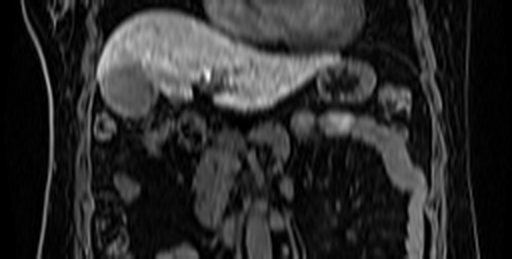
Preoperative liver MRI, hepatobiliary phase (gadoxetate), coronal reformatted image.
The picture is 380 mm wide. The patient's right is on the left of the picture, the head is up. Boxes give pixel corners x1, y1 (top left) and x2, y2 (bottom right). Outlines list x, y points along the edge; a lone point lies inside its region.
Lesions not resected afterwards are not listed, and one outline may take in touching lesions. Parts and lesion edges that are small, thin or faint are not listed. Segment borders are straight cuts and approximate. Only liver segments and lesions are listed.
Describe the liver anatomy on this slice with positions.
Couinaud segment II lies at (238, 63). Couinaud segment III lies at (238, 94). Couinaud segment IV lies at (170, 50).
No resected lesion lies on this slice.